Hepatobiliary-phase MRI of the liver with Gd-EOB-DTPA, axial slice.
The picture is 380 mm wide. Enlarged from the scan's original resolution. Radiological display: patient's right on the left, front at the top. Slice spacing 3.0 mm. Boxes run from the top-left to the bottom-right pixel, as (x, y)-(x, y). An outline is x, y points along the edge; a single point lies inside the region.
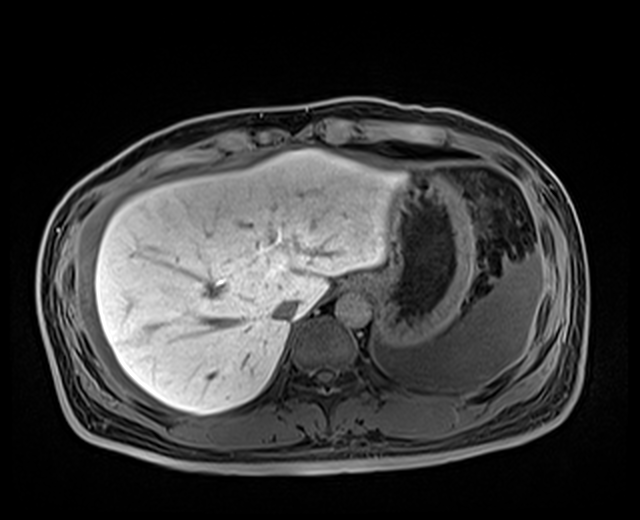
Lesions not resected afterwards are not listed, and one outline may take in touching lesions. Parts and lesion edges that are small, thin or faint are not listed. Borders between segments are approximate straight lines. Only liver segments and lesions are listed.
Segment I occupies outline (288, 272) (315, 274) (327, 280) (325, 293) (299, 317) (296, 317) (298, 304) (280, 299) (278, 295) (280, 280). Segment II lies at outline (310, 148) (374, 170) (403, 176) (387, 206) (383, 257) (375, 265) (350, 269) (331, 277) (294, 269) (286, 212) (278, 180) (268, 160) (286, 152). Segment IV occupies outline (262, 162) (269, 162) (277, 180) (287, 224) (289, 253) (295, 270) (281, 276) (277, 293) (246, 277) (132, 201) (138, 194) (164, 184) (247, 170). Segment VII is seen at outline (266, 316) (287, 322) (289, 326) (269, 379) (251, 399) (211, 413) (174, 407) (144, 389) (122, 367) (104, 331) (208, 320) (253, 320). Segment VIII lies at outline (130, 200) (246, 278) (275, 292) (281, 301) (273, 313) (253, 319) (208, 319) (135, 329) (104, 329) (96, 301) (98, 254) (110, 220).